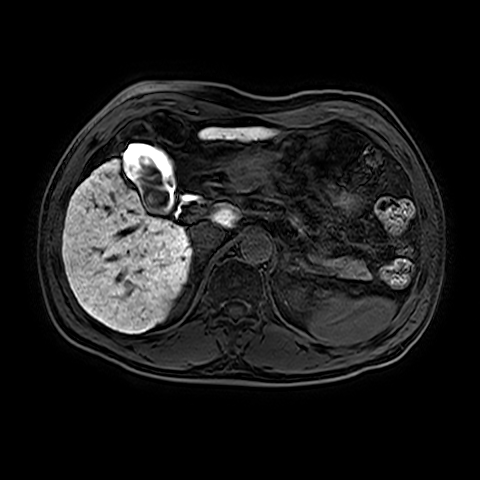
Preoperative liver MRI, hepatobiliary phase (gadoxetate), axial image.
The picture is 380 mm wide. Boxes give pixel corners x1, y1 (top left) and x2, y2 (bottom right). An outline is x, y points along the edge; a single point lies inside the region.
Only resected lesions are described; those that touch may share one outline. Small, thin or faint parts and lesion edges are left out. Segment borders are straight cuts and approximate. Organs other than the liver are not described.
Located structures:
- Segment I (caudate lobe): outline 224,205 230,207 236,215 234,222 230,226 222,225 214,219 215,213 221,206
- Segment III (left lateral section, inferior): outline 210,127 221,127 222,128 262,127 273,130 274,134 266,138 250,139 249,140 241,140 235,138 228,139 227,138 203,138 201,137 200,136 201,131
- Segment V (right anterior section, inferior): outline 112,160 118,162 119,177 125,186 137,195 144,213 151,218 178,226 182,229 185,240 63,259 63,234 69,202 76,189 97,168
- Segment VI (right posterior section, inferior): outline 185,241 184,248 188,252 185,280 164,318 143,331 129,333 106,325 80,304 70,286 63,260
No resected lesion lies on this slice.